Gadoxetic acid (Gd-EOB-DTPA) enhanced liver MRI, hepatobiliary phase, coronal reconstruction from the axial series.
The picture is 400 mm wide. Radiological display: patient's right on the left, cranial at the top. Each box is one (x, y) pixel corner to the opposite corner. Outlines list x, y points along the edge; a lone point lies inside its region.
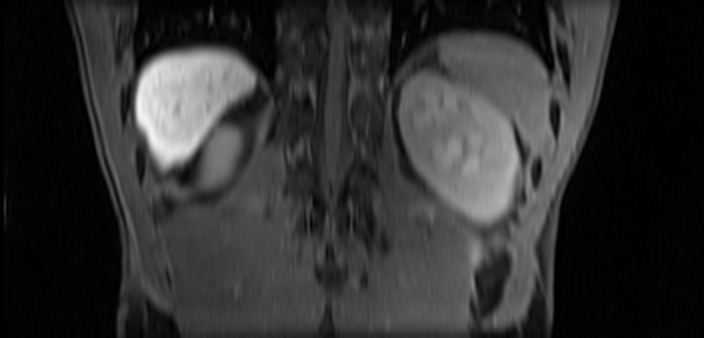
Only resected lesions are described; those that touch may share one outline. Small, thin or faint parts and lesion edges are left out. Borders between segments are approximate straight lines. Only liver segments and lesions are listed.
Anatomy and findings:
- Couinaud segment VI: outline 136,111 219,111 219,114 189,157 174,168 161,168 156,162 156,154 150,151 146,133 136,125
- Couinaud segment VII: outline 178,48 223,48 225,53 234,53 255,70 255,88 241,94 222,110 136,110 136,85 142,70 148,67 148,59 164,58 167,53 176,53
No lesion that was later resected is cut by this slice.